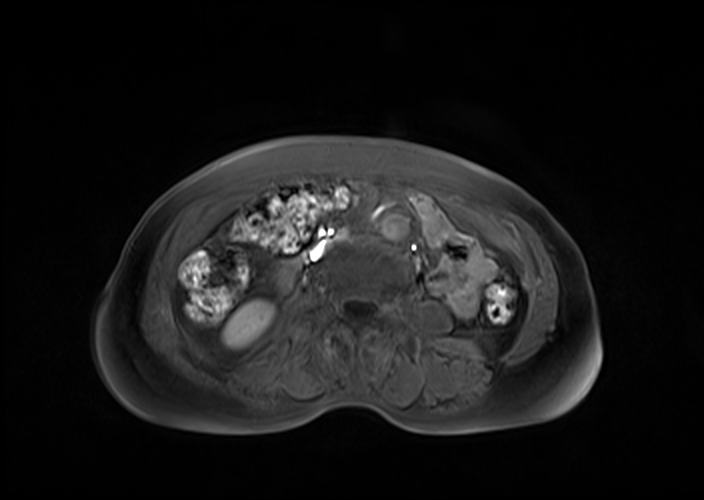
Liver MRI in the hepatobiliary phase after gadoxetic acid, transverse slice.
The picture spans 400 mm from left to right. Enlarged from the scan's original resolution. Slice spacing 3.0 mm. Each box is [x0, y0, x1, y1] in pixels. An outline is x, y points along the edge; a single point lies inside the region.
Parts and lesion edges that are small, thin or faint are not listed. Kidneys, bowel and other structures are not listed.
Right paraspinal musculature: outline 304,322 309,324 310,330 321,334 329,361 335,368 333,377 324,377 321,385 299,397 266,393 240,383 240,374 248,364 253,364 278,336 285,340. The left paraspinal musculature lies at (409, 371).